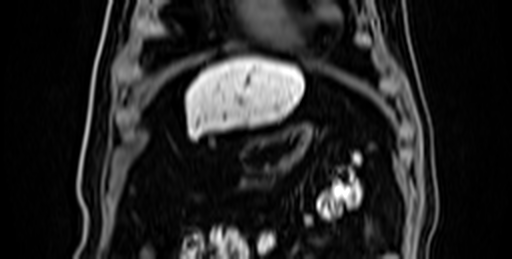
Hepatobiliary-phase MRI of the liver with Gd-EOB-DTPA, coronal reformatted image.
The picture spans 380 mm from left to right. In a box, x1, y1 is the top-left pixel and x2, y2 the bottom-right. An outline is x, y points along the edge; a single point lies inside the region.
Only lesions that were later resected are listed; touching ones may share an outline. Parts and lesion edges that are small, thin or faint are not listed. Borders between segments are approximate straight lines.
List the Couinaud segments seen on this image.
Segments II and III.
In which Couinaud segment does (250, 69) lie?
Segment II (left lateral section, superior).
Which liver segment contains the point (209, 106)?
Segment III (left lateral section, inferior).